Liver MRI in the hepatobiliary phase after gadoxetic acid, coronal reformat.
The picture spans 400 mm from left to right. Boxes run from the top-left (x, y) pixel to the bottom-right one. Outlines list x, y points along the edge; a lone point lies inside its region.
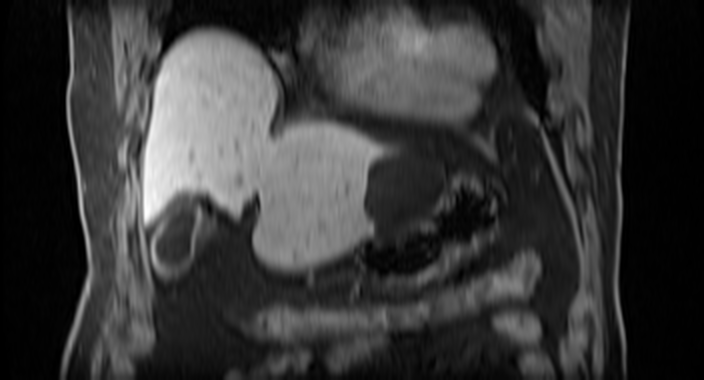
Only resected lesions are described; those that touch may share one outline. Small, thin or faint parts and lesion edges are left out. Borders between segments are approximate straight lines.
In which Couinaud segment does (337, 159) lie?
Segment II (left lateral section, superior).
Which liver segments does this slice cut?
Segments II, III, IV, V and VIII.
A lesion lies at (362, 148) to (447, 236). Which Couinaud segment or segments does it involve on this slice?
Segments II and III.
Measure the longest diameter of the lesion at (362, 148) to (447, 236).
About 57 mm.
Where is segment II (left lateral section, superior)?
Outline 305,116 334,121 391,153 403,148 430,153 437,164 445,164 445,188 270,189 284,159 310,146 293,142 290,130 300,127.
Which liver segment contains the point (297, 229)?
Segment III (left lateral section, inferior).
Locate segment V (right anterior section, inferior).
Outline 142,185 177,185 175,199 168,200 161,215 157,215 154,221 149,221 143,230.
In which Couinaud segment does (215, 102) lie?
Segment IV (left medial section).
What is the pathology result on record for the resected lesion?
Hepatic cyst.